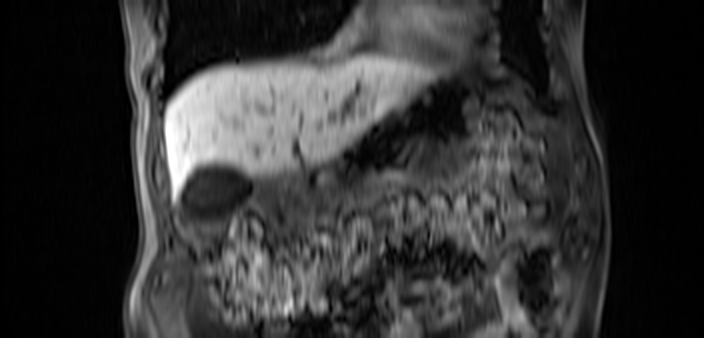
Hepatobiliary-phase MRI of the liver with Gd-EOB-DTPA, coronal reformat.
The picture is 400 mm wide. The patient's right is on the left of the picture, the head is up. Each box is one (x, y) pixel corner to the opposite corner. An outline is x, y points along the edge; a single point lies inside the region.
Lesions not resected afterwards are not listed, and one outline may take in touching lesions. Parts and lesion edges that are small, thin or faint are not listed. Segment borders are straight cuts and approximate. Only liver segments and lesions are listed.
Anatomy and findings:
- Segment II (left lateral section, superior): outline 349,58 400,58 403,63 418,63 421,69 445,72 435,83 427,83 400,105 393,105 364,131 306,131 310,122 328,109 326,96 338,88 332,80 342,77 338,64
- Segment III (left lateral section, inferior): outline 295,132 363,132 363,135 355,136 346,147 341,147 335,157 325,157 322,163 307,163
- Segment IV (left medial section): outline 253,58 298,58 341,75 331,80 337,88 325,96 327,109 293,133 299,167 258,179 240,163 221,163 207,142 182,131 194,98 190,80 213,63
- Segment V (right anterior section, inferior): outline 166,132 186,132 189,137 196,137 199,143 207,143 213,149 213,157 219,159 218,163 199,163 193,168 178,200 170,199 172,186 164,146
- Segment VIII (right anterior section, superior): outline 185,79 189,80 189,88 193,98 187,114 181,117 183,122 181,131 165,131 164,112 168,101 172,98 178,85 182,85